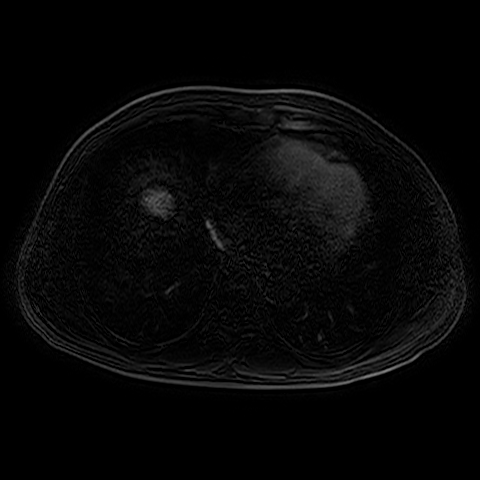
Preoperative liver MRI, hepatobiliary phase (gadoxetate), transverse slice.
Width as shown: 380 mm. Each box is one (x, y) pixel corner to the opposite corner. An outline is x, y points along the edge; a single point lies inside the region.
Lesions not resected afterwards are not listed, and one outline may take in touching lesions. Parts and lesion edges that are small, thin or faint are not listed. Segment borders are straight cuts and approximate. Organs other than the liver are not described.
{"segment VIII": "(156, 201)"}
No resected lesion lies on this slice.